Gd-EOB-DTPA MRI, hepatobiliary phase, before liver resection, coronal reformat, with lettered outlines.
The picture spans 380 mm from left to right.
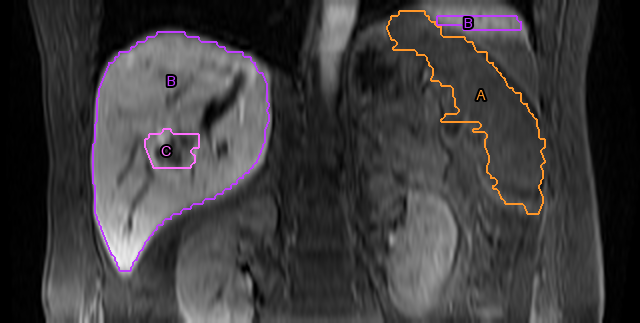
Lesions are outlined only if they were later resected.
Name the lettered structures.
A: spleen
B: liver
C: liver lesion (later resected)